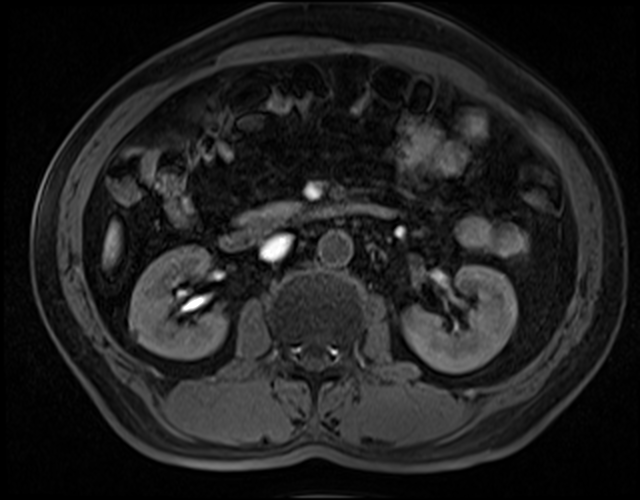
Gadoxetic acid (Gd-EOB-DTPA) enhanced liver MRI, hepatobiliary phase, transverse slice.
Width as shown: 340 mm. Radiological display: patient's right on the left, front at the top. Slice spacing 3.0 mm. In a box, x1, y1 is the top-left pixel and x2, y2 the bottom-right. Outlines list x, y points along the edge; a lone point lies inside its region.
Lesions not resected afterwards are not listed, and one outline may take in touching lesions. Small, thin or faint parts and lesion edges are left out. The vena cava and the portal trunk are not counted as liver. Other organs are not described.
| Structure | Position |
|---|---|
| liver | x1=104 y1=216 x2=119 y2=269 |
| right back muscle group (paraspinal) | x1=164 y1=378 x2=309 y2=445 |
| left back muscle group (paraspinal) | x1=320 y1=378 x2=465 y2=445 |
No lesion that was later resected is cut by this slice.